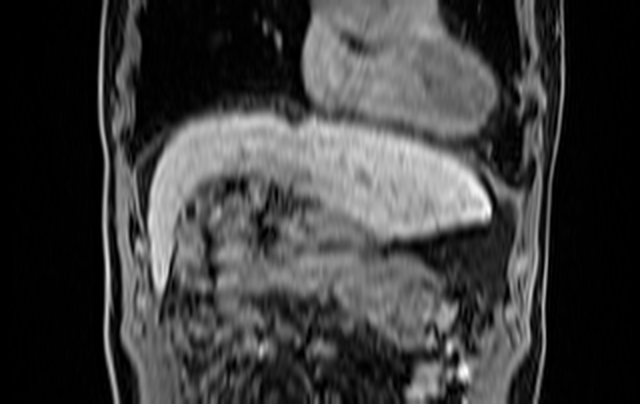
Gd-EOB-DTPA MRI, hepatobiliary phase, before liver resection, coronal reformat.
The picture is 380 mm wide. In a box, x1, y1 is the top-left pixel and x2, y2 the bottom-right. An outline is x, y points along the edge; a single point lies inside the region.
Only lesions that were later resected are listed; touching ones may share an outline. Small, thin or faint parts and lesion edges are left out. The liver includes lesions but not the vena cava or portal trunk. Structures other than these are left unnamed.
The liver is seen at outline 249,111 282,116 294,130 318,116 339,126 350,121 416,131 426,146 473,167 491,198 491,220 451,226 437,236 380,236 347,226 342,211 299,196 292,181 231,171 201,181 179,203 167,281 155,297 148,208 158,152 175,131 203,116.